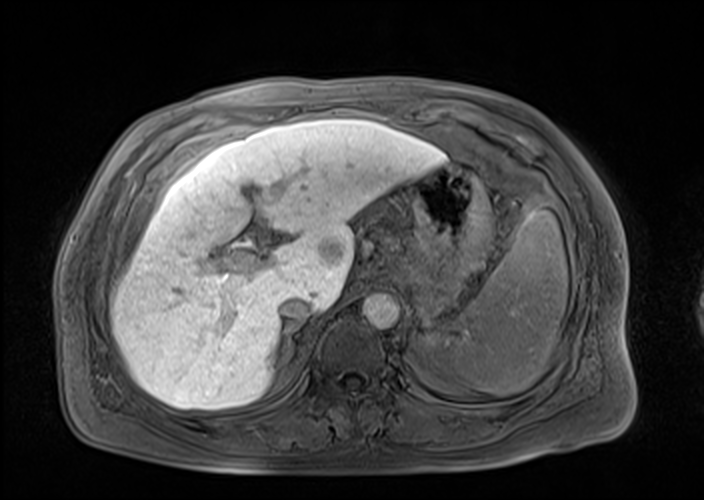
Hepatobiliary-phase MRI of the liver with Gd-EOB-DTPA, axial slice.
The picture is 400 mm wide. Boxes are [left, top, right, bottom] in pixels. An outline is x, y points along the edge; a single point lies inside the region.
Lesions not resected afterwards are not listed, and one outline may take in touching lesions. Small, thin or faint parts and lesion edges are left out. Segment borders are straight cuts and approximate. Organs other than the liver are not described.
S1 is seen at outline 344,224 353,234 353,261 339,299 329,309 314,311 303,299 286,299 280,295 272,277 278,256 272,250 318,228. S3 is seen at outline 334,118 369,120 423,138 441,148 447,154 447,161 413,183 394,187 387,195 360,209 343,225 326,225 307,233 272,229 254,211 254,180 244,140 272,126. S4 is seen at outline 236,142 245,144 253,180 253,211 241,233 227,241 212,243 195,227 158,211 166,192 188,170 208,154. S5 is seen at outline 156,212 195,228 212,244 217,244 207,252 207,257 220,272 245,274 271,266 273,283 279,295 285,298 283,305 279,309 258,307 257,303 120,283. S6 lies at outline 120,284 245,302 257,304 258,308 277,310 279,345 271,385 263,395 233,409 178,409 148,395 132,381 116,339 114,300. Lesion: outline 322,234 333,234 337,236 338,240 341,240 343,244 343,261 339,265 332,263 327,267 322,267 318,263 316,244, in S1, 20 mm across on this slice, hypointense to the surrounding liver.